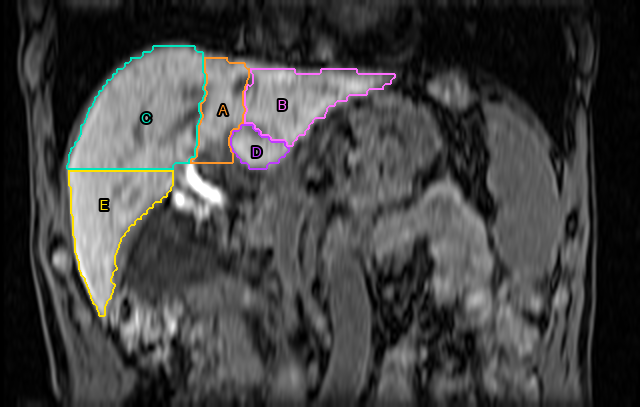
Preoperative liver MRI, hepatobiliary phase (gadoxetate), coronal reformatted image, with regions outlined and lettered.
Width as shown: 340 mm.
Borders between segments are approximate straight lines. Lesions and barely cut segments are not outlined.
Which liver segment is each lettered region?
A: segment 4
B: segment 2
C: segment 8
D: segment 1
E: segment 5